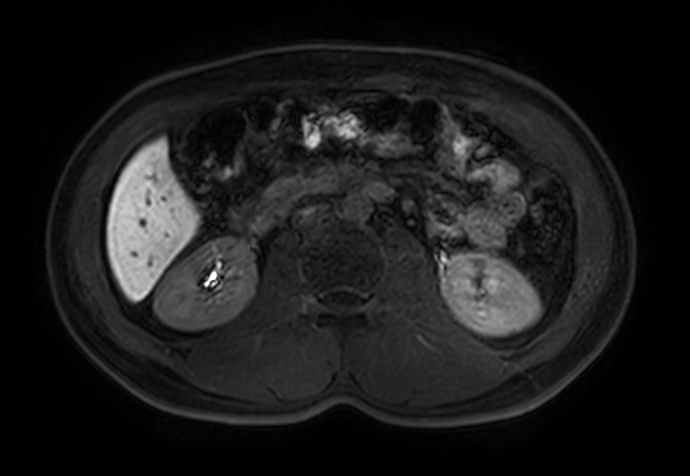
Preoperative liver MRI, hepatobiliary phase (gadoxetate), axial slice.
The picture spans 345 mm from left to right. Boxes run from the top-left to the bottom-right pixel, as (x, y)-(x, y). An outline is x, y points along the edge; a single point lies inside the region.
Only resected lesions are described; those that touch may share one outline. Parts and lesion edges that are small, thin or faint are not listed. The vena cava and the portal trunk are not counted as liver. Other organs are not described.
The liver occupies outline (160, 140) (167, 146) (169, 169) (193, 208) (195, 227) (151, 289) (141, 299) (132, 299) (122, 289) (110, 261) (110, 206) (120, 176) (132, 158). The right paraspinal muscle group lies at outline (292, 322) (299, 324) (294, 336) (323, 338) (333, 352) (333, 373) (313, 391) (280, 397) (273, 387) (266, 387) (267, 397) (244, 397) (218, 391) (190, 371) (186, 356) (198, 344) (251, 342) (263, 338) (276, 326). Left paraspinal muscle group: outline (390, 322) (399, 322) (436, 346) (485, 350) (499, 360) (499, 373) (479, 391) (455, 399) (382, 399) (358, 381) (348, 356) (356, 342) (387, 334).